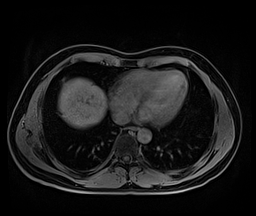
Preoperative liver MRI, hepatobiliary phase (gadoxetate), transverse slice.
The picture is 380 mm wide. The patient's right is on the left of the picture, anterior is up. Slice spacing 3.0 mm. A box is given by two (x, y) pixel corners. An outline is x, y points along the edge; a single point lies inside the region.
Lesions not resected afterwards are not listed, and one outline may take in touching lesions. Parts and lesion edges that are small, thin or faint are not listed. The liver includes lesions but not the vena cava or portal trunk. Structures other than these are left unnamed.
The liver lies at (57, 78)-(107, 126).
No resected lesion lies on this slice.